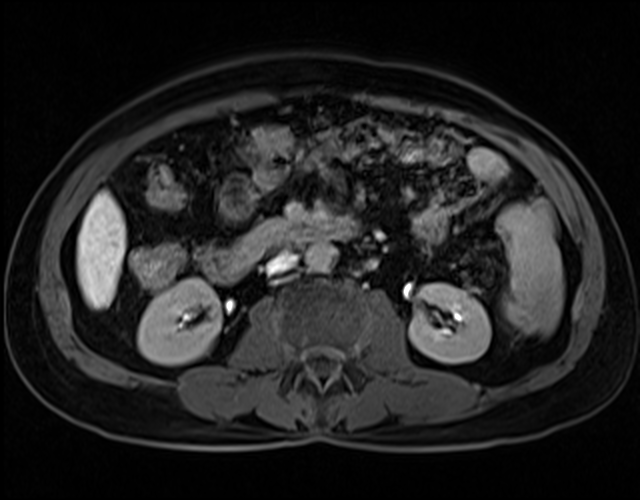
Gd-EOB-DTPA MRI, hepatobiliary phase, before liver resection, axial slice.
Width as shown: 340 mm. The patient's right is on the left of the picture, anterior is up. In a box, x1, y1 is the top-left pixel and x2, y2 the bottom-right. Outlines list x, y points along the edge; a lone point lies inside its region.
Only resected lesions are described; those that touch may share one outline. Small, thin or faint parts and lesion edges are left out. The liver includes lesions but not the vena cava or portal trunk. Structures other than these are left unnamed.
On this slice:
- Liver: x1=78 y1=192 x2=125 y2=307
- Right paraspinal muscle group: x1=180 y1=378 x2=313 y2=429
- Left paraspinal muscle group: x1=326 y1=382 x2=473 y2=431